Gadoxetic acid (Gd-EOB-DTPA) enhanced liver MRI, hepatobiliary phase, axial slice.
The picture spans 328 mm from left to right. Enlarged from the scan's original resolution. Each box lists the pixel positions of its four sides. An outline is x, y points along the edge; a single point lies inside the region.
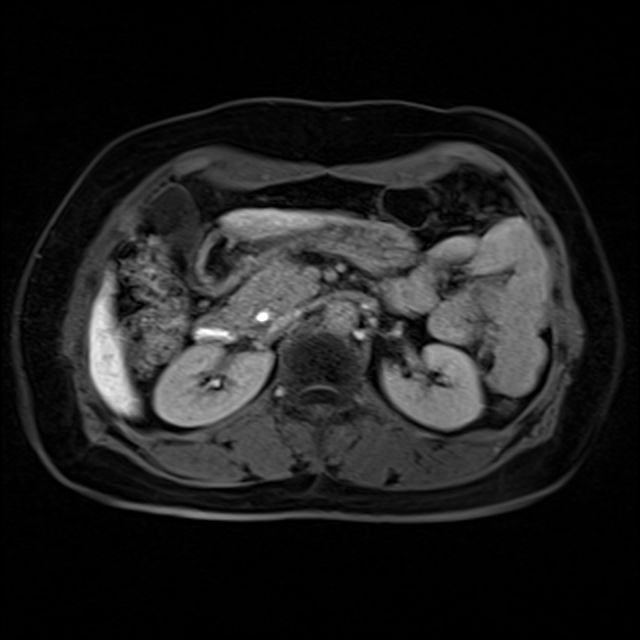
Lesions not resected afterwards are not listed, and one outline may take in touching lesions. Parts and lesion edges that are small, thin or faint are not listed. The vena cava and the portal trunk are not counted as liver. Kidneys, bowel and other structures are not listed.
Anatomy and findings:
- Liver: outline (108, 270) (117, 273) (111, 286) (107, 319) (113, 337) (121, 346) (127, 377) (141, 404) (141, 411) (133, 417) (124, 417) (110, 409) (98, 395) (88, 373) (92, 306) and box left=218, top=208, right=365, bottom=239
- Right paraspinal muscle group (erector spinae): left=156, top=416, right=311, bottom=479
- Left paraspinal muscle group (erector spinae): left=322, top=422, right=497, bottom=485
No resected lesion lies on this slice.